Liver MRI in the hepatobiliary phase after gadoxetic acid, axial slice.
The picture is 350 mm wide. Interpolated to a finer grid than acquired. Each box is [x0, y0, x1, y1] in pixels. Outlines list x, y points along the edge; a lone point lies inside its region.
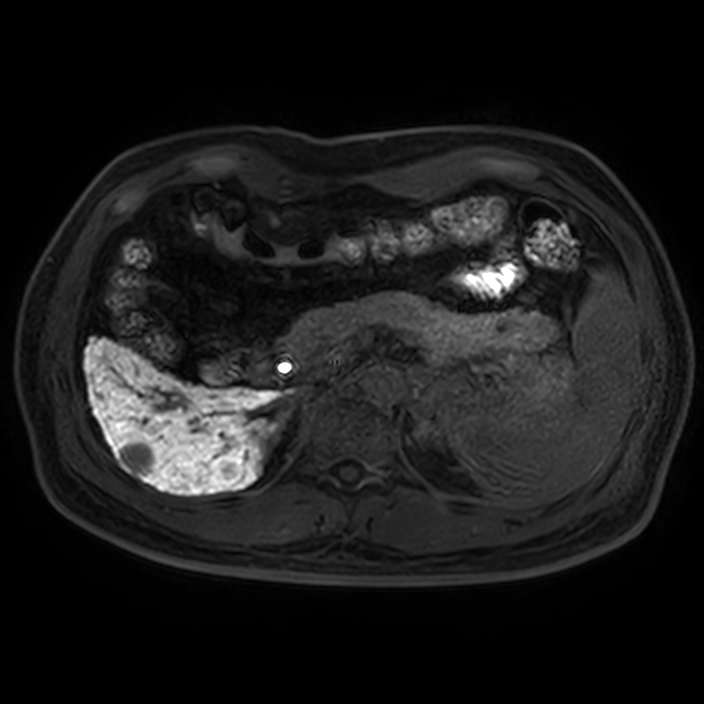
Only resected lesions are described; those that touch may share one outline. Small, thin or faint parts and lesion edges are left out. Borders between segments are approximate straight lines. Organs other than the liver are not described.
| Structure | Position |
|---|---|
| Couinaud segment V | outline 92,340 107,340 129,350 182,388 281,390 291,395 260,403 245,417 118,459 88,395 84,358 |
| Couinaud segment VI | outline 246,416 257,418 267,430 261,448 263,463 249,485 233,493 172,495 118,461 |
No lesion that was later resected is cut by this slice.